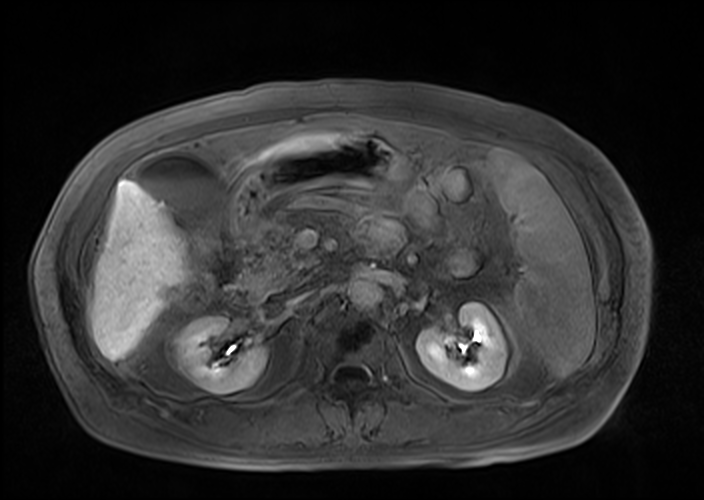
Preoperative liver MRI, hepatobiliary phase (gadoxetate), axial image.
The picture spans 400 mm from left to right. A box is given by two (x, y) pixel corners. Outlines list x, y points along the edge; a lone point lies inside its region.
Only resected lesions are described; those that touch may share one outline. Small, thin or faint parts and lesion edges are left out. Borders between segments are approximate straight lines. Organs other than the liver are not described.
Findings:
- Couinaud segment III: (308, 143)
- Couinaud segment V: outline (122, 178) (143, 188) (167, 212) (171, 223) (183, 236) (185, 273) (171, 287) (102, 255) (110, 237) (112, 216) (118, 203) (118, 182)
- Couinaud segment VI: outline (100, 256) (107, 256) (123, 264) (124, 268) (167, 286) (167, 307) (151, 322) (137, 349) (119, 361) (110, 361) (92, 339) (96, 266)